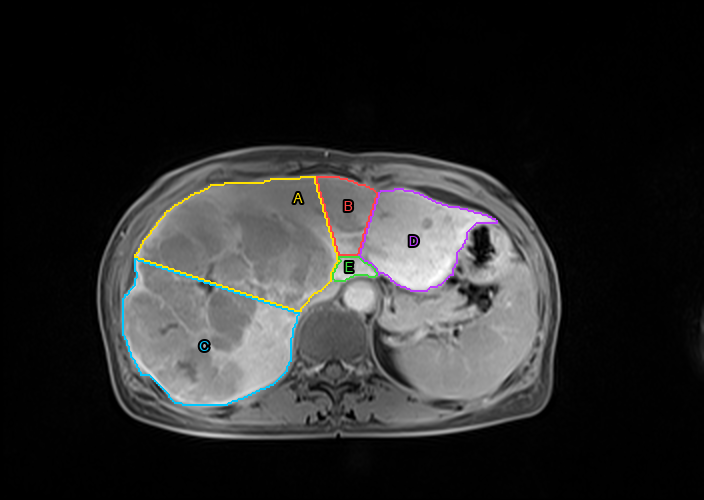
Gd-EOB-DTPA MRI, hepatobiliary phase, before liver resection, axial slice, with regions outlined and lettered.
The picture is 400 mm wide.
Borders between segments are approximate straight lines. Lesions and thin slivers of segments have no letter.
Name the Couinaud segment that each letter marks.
A: segment VIII (right anterior section, superior)
B: segment IV (left medial section)
C: segment VII (right posterior section, superior)
D: segment II (left lateral section, superior)
E: segment I (caudate lobe)